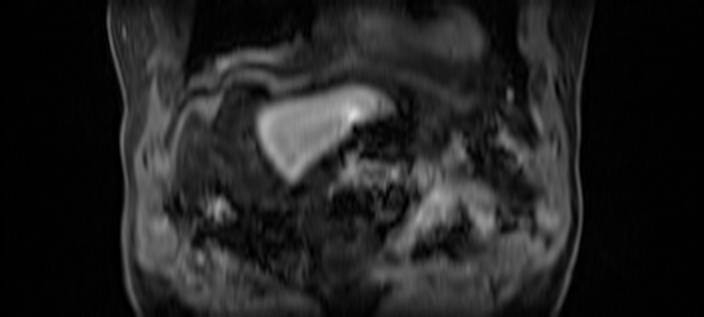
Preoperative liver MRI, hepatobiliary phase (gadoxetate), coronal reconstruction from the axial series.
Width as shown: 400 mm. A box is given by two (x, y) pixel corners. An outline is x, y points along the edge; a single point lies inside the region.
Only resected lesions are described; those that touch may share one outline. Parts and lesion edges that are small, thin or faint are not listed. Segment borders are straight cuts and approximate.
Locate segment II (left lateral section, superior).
(292, 85)-(377, 110).
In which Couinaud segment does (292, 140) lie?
Segment III (left lateral section, inferior).
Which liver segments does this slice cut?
Segments II, III and IV.
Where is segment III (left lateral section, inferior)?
(260, 111)-(369, 179).